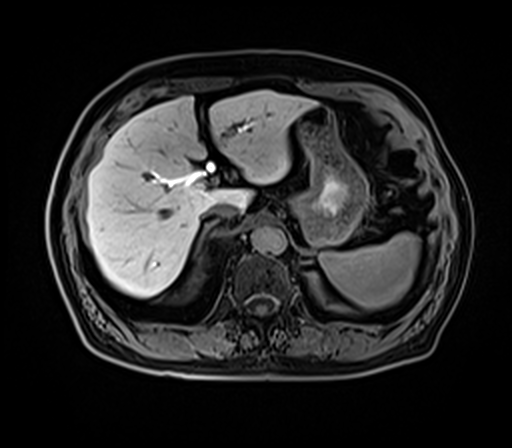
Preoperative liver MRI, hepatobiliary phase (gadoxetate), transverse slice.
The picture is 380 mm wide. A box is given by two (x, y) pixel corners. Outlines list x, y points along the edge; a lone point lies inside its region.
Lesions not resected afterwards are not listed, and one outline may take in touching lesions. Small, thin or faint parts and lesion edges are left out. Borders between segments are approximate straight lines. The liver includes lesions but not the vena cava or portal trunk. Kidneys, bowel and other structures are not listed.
Liver: outline (184, 96) (193, 98) (197, 139) (205, 148) (201, 159) (187, 158) (189, 171) (185, 181) (203, 186) (206, 192) (247, 188) (253, 195) (243, 213) (229, 203) (214, 203) (204, 209) (199, 214) (197, 229) (175, 279) (153, 295) (134, 295) (112, 283) (98, 263) (88, 225) (88, 180) (100, 163) (106, 144) (118, 130) (142, 112) and box (210, 90)-(315, 183). The spleen lies at (320, 234)-(419, 305).